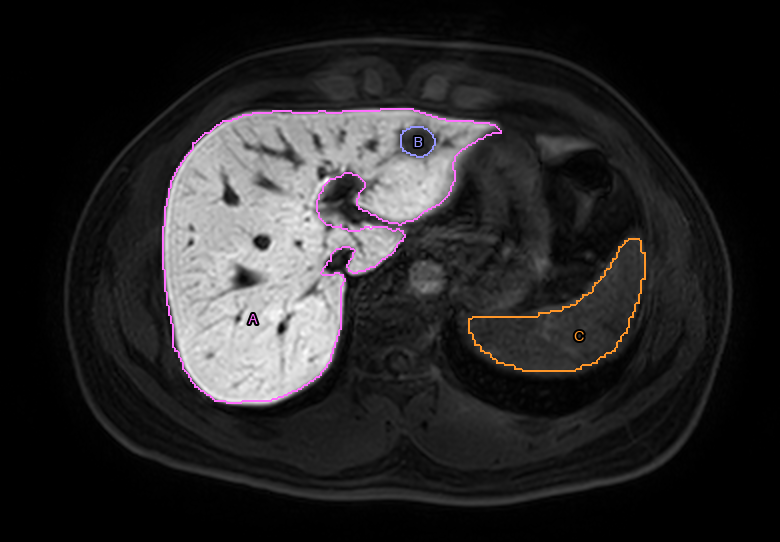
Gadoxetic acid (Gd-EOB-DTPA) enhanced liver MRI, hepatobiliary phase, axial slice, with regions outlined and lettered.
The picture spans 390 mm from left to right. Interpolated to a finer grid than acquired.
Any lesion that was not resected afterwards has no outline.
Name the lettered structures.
A: liver
B: liver lesion (later resected)
C: spleen